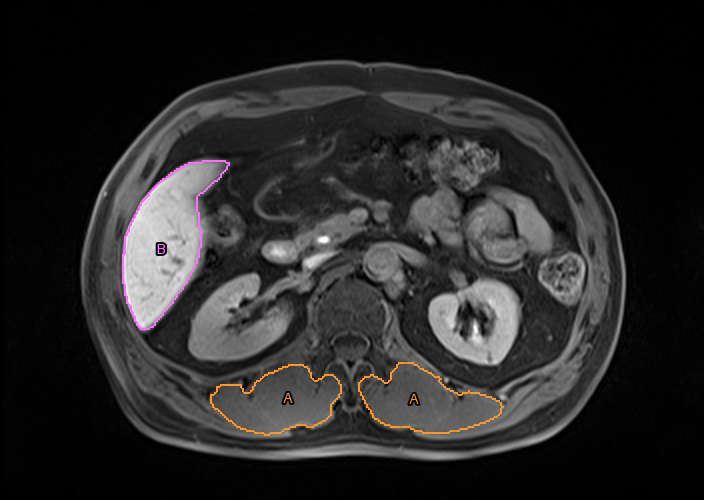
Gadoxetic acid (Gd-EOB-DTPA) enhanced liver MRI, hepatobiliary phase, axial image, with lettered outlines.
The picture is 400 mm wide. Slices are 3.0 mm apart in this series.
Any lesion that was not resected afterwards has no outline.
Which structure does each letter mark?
A: paraspinal musculature
B: liver